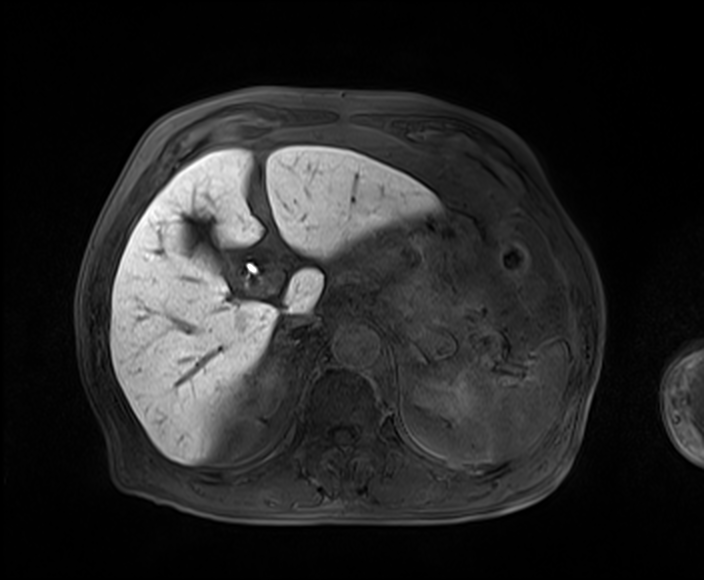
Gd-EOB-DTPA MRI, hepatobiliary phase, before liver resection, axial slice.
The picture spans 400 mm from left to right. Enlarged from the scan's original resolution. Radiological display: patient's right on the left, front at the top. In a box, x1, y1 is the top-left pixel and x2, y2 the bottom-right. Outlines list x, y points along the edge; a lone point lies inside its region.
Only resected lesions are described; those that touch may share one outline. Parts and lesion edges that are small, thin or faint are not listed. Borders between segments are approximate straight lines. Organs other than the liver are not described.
Couinaud segment I lies at (304, 290). Couinaud segment III: (324, 198). Couinaud segment IV lies at (213, 185). Couinaud segment V lies at (165, 294). Couinaud segment VI: (177, 392).